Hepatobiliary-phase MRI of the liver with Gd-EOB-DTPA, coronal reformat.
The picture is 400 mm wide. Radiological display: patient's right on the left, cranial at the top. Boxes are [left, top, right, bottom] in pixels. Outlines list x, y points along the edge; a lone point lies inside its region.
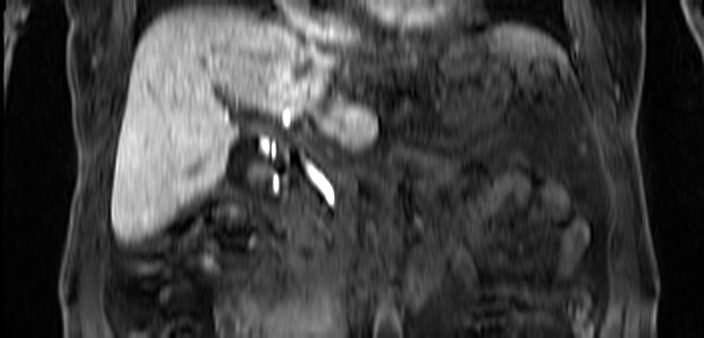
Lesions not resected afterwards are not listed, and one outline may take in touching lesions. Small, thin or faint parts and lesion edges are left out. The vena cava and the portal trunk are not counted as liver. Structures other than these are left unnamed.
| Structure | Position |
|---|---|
| liver | outline 190,0 240,5 303,48 324,53 331,67 323,104 330,106 340,95 351,106 370,111 377,130 366,147 345,147 320,130 304,105 298,110 239,110 221,178 177,205 162,226 127,242 112,220 112,191 132,64 152,22 |